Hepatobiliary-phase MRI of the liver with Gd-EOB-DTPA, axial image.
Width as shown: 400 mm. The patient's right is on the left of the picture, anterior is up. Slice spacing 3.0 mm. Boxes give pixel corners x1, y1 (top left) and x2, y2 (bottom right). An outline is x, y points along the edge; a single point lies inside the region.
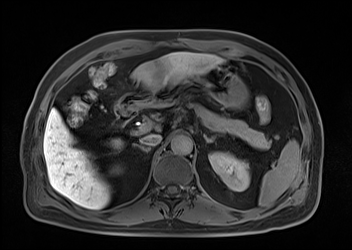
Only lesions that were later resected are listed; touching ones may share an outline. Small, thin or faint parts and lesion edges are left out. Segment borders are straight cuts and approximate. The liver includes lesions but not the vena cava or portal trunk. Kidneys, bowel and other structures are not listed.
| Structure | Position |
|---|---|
| liver | outline 52,107 54,107 59,114 68,133 74,140 74,147 88,153 96,172 102,180 109,184 111,188 111,195 108,202 99,209 86,209 85,207 77,205 61,193 59,193 49,183 46,161 43,152 43,140 48,114 and box x1=132 y1=52 x2=226 y2=86 |
| spleen | outline 291,142 296,147 296,165 290,182 274,198 266,203 261,203 261,187 263,186 265,176 276,168 281,151 |
| right back muscle group (paraspinal) | x1=110 y1=199 x2=168 y2=222 |
| left back muscle group (paraspinal) | x1=173 y1=195 x2=236 y2=222 |
| focal liver lesion | x1=154 y1=63 x2=163 y2=80; in S3; 20 mm across on this slice; hypointense to the surrounding liver |